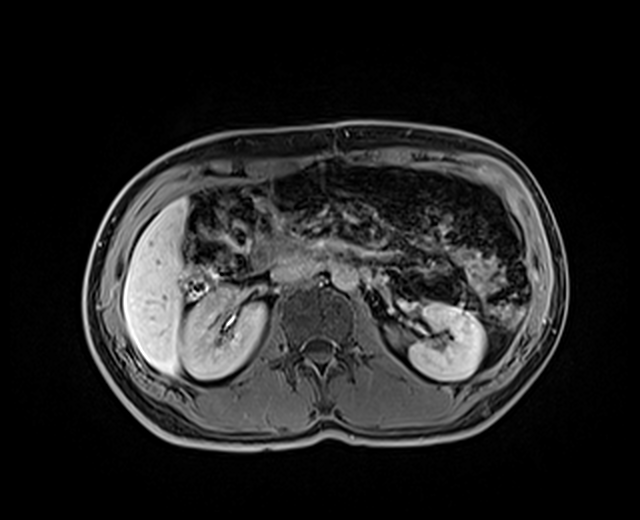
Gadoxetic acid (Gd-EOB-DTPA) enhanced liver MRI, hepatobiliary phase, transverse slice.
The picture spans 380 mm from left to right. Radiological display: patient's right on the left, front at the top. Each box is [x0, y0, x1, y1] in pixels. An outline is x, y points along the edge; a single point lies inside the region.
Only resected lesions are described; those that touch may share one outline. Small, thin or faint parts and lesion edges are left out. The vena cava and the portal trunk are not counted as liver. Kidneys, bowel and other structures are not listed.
The liver lies at outline 182,196 187,198 187,207 181,226 177,280 181,290 181,313 177,324 177,355 181,371 164,375 148,363 130,337 124,315 124,284 140,236 144,235 162,208 177,202. Right back muscle group (paraspinal): outline 272,372 283,374 290,384 295,384 298,376 315,384 315,403 307,423 301,427 242,429 214,423 200,413 196,403 198,396 231,392. The left back muscle group (paraspinal) occupies outline 358,368 377,370 414,386 451,392 453,405 435,419 397,425 350,423 332,403 330,382 338,376 351,376.
No resected lesion lies on this slice.